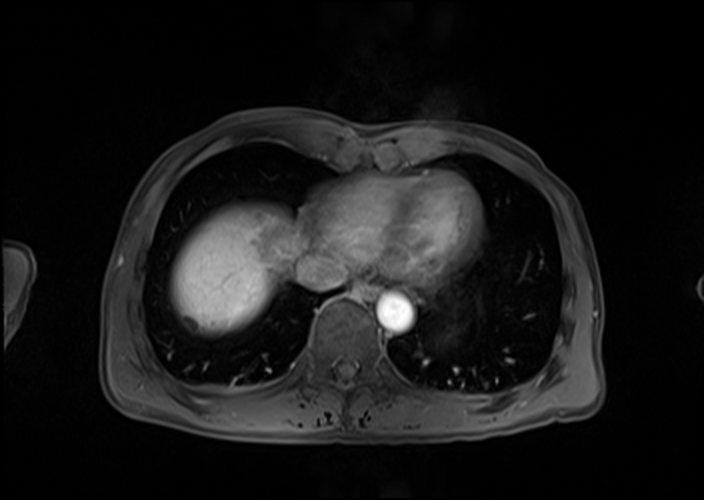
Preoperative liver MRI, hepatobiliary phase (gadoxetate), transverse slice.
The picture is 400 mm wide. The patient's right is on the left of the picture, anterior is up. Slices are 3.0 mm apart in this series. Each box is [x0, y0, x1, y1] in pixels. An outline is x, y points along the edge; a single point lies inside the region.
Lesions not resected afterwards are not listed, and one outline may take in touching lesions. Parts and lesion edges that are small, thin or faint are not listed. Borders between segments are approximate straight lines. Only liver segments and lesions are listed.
Located structures:
- Segment 4: outline 232,208 259,208 273,214 291,238 291,251 283,257 274,257 214,217
- Segment 7: outline 266,292 267,295 263,303 251,315 231,327 208,331 202,329 195,321 190,319 192,316 240,300 247,300
- Segment 8: outline 210,218 217,218 279,261 265,293 188,317 178,305 174,274 190,238
No resected lesion lies on this slice.